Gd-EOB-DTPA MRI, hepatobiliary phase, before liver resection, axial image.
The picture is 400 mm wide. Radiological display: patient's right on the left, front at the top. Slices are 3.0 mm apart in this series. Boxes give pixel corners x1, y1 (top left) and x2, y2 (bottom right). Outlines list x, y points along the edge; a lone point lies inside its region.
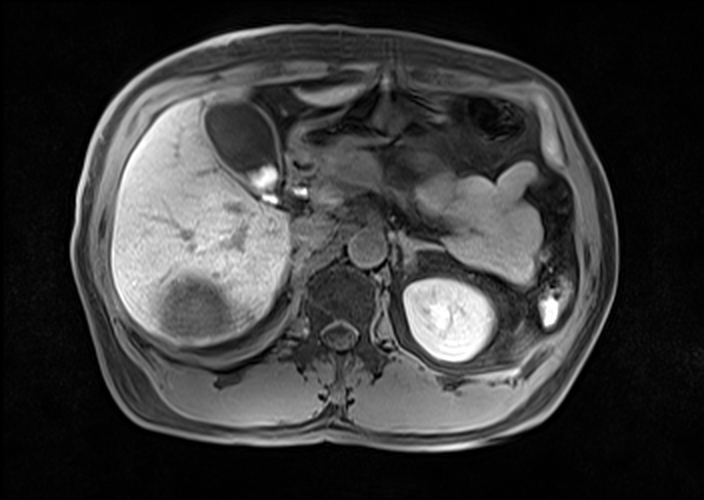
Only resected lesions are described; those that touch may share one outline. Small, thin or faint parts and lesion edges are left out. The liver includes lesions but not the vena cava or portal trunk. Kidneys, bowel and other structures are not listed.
{"liver": "box x1=112 y1=86 x2=287 y2=343 and outline 358,84 365,84 365,87 359,91 356,91 351,97 348,97 343,101 338,101 333,105 314,105 309,101 304,101 299,95 296,95 296,92 294,91 294,88 299,88 304,92 323,92 324,90 331,90 332,88 357,86", "right back muscle group (paraspinal)": "x1=168 y1=362 x2=331 y2=419", "left back muscle group (paraspinal)": "x1=344 y1=364 x2=509 y2=427", "liver lesion": "x1=158 y1=274 x2=235 y2=341; measuring 45 mm on this slice; darker than the surrounding parenchyma"}